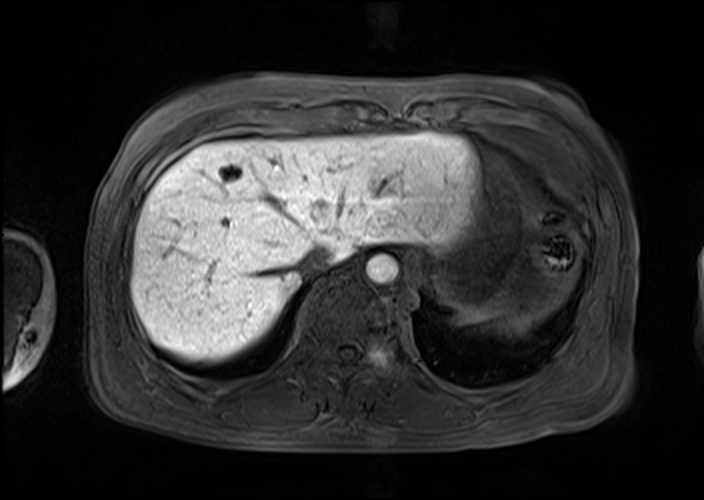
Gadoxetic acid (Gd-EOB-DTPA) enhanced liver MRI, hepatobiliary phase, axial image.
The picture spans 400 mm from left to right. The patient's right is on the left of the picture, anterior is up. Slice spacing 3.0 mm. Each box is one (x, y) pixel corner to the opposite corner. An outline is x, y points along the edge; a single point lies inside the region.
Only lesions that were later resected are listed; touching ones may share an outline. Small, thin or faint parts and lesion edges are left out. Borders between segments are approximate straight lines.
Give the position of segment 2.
Outline 424,132 461,138 473,150 477,162 477,191 463,233 443,247 432,247 423,241 358,245 353,237 332,229 326,189 326,138 413,136.
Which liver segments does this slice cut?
Segments 1, 2, 4, 7 and 8.
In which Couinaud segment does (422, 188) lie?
Segment 2.
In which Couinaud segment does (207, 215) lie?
Segment 8.